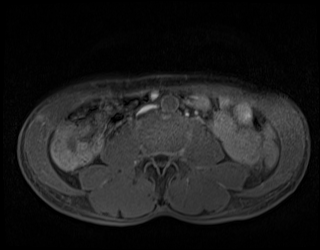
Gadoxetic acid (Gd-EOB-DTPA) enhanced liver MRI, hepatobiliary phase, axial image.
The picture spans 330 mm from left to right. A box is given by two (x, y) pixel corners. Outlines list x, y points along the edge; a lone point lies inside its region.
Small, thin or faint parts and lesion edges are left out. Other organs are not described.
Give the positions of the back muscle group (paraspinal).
Right back muscle group (paraspinal): (92, 174)-(154, 217). The left back muscle group (paraspinal) occupies (167, 173)-(229, 214).